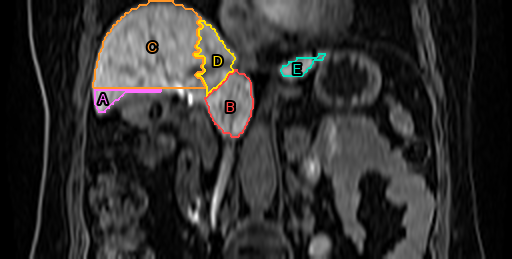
Hepatobiliary-phase MRI of the liver with Gd-EOB-DTPA, coronal reconstruction from the axial series, with lettered outlines.
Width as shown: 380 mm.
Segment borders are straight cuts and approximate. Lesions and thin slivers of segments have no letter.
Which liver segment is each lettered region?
A: S5
B: S1
C: S8
D: S4
E: S2